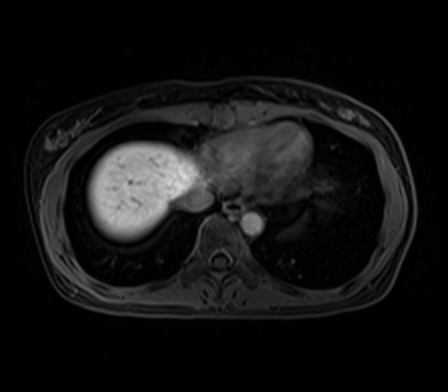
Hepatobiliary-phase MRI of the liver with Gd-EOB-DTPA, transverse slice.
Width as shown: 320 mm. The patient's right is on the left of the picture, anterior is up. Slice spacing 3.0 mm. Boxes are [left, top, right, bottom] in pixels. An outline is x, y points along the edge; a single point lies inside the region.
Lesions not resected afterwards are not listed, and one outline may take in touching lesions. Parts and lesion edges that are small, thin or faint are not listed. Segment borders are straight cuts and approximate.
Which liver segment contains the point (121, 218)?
Segment VII (right posterior section, superior).
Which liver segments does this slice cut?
Segments IV, VII and VIII.
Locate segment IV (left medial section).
Outline 158,146 165,146 166,148 171,148 174,152 177,152 178,154 181,154 184,158 187,158 193,164 193,167 197,172 197,177 195,178 195,181 192,183 186,177 186,174.